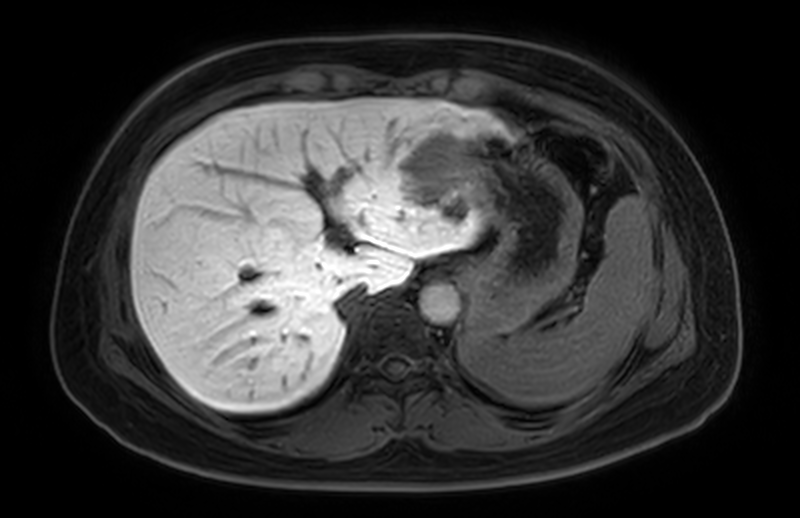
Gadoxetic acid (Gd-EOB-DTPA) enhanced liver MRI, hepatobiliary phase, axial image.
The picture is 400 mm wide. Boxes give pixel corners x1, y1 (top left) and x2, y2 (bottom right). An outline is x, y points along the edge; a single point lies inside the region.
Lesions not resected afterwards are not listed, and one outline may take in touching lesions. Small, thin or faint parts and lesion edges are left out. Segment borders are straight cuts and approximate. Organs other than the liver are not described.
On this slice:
- Segment I: outline 362,244 377,246 409,258 413,262 409,275 401,283 380,289 369,297 364,295 368,290 363,285 354,285 344,289 336,271 336,264 342,254 351,254
- Segment III: outline 358,98 451,102 491,110 513,124 515,143 508,145 492,135 483,152 493,174 495,211 477,241 463,249 410,259 366,243 340,223 326,195 328,168 312,104
- Segment IV: outline 276,102 305,102 313,106 327,179 315,169 308,169 303,176 303,189 321,210 323,243 341,254 337,263 223,199 156,169 176,144 218,114
- Segment VII: outline 288,304 331,304 345,333 321,385 275,409 236,411 198,399 166,369 142,327 142,322 164,318
- Segment VIII: outline 154,168 223,200 335,264 343,286 339,297 333,303 260,305 140,321 132,295 132,234 140,196
- Liver lesion: outline 430,134 451,138 479,164 477,199 463,223 444,221 439,207 420,207 398,185 398,164 404,152; lying in segment III; longest diameter 48 mm here; hypointense relative to the liver